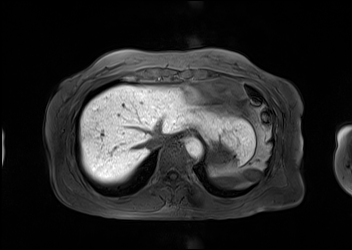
Gd-EOB-DTPA MRI, hepatobiliary phase, before liver resection, axial slice.
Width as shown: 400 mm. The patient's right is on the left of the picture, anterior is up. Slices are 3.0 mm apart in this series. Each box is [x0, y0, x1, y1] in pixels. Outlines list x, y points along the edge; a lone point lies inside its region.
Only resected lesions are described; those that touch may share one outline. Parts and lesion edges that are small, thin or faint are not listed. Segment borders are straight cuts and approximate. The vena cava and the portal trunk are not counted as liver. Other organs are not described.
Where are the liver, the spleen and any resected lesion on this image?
Liver: outline 123,85 176,88 197,108 221,117 245,119 254,134 251,156 238,164 236,156 225,143 209,143 195,126 189,125 173,132 150,134 137,146 146,149 147,154 123,179 102,181 95,178 83,163 81,117 94,98. The spleen is seen at outline 219,178 223,178 224,179 225,178 233,178 235,179 236,182 235,184 229,187 224,187 221,185 217,184 216,181 and outline 247,170 257,170 258,171 259,171 260,175 257,179 256,179 255,180 251,180 250,179 249,179 248,177 246,177 244,174 245,171 246,171.